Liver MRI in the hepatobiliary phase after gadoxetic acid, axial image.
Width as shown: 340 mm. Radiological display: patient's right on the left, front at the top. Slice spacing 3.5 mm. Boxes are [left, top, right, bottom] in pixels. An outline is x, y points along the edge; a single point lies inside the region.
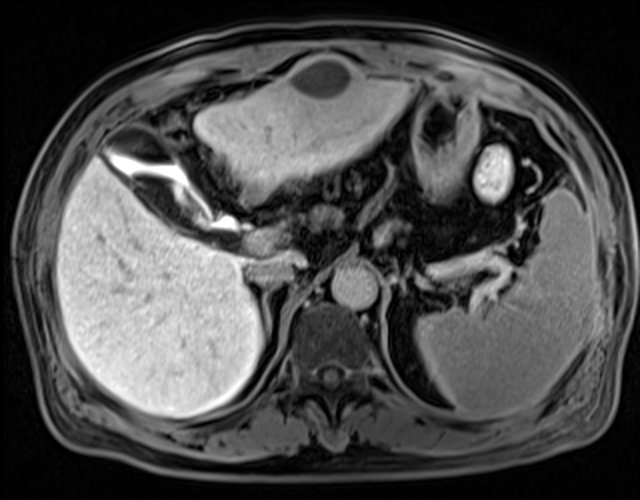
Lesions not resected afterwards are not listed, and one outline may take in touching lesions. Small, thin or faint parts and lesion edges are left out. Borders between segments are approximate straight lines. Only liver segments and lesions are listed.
Segment 1 lies at (293, 257). Segment 3 occupies outline 324,52 349,56 368,76 407,82 409,103 361,153 345,163 315,177 292,181 267,201 252,201 228,162 192,131 190,118 200,106 259,90 291,68 296,60. Segment 5 lies at outline 94,156 164,226 212,250 239,258 241,279 58,275 58,244 66,206. Segment 6 is seen at outline 58,276 241,280 253,294 263,320 261,357 237,395 225,405 195,417 164,417 144,411 98,381 80,359 66,329. The liver lesion is seen at outline 316,58 341,60 351,74 349,87 333,101 316,101 288,83 288,76, located in segment 3, longest diameter 34 mm here, hypointense to the surrounding liver.